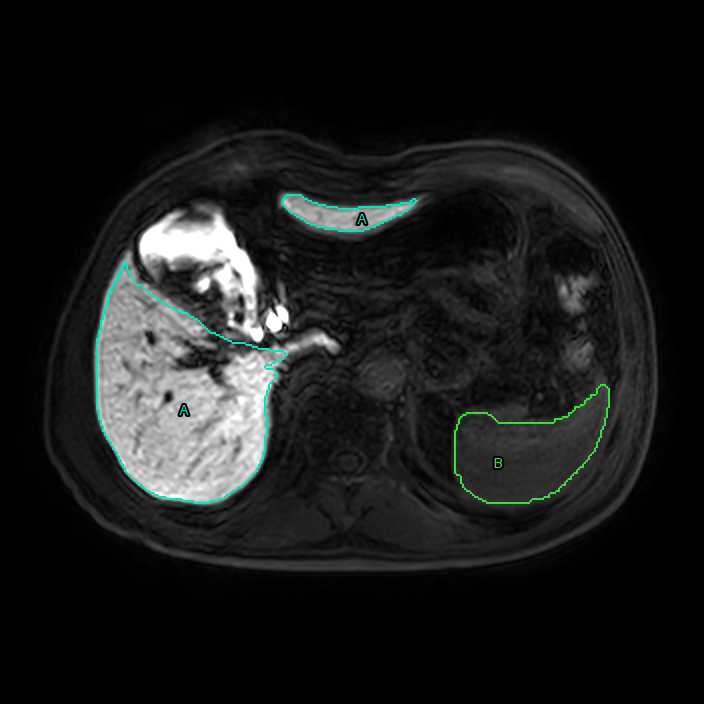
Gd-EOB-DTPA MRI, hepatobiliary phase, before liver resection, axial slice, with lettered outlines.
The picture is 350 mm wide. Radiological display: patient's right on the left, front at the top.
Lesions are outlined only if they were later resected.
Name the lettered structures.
A: liver
B: spleen